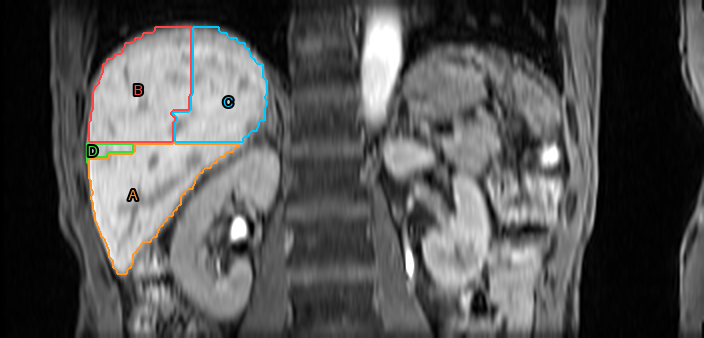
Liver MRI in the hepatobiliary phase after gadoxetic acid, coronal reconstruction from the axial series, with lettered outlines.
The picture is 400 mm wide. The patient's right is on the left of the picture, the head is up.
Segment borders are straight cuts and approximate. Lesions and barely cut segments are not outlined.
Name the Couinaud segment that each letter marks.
A: segment VI
B: segment VIII
C: segment VII
D: segment V